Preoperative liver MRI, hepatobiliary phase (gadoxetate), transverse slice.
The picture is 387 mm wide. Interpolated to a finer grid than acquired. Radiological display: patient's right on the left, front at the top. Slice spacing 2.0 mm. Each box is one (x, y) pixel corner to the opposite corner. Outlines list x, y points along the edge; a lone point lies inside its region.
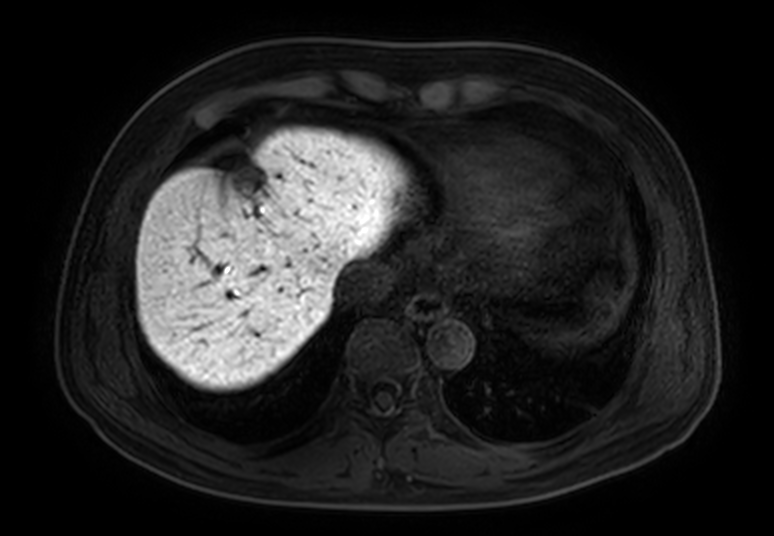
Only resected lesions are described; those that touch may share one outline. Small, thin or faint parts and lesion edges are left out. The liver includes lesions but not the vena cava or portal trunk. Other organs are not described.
{"liver": "outline 280,128 369,132 415,172 419,215 377,251 345,262 333,282 329,313 289,359 259,381 229,389 208,387 160,361 140,325 136,266 142,224 152,198 176,172 192,162 207,162 224,172 249,170 254,163 250,146"}